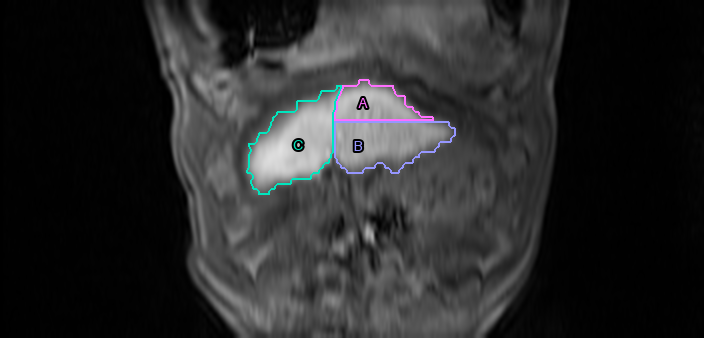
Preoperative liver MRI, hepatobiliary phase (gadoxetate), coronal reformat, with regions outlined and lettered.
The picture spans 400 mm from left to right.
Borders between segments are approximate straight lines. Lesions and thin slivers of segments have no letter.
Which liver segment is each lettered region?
A: Couinaud segment II
B: Couinaud segment III
C: Couinaud segment IV